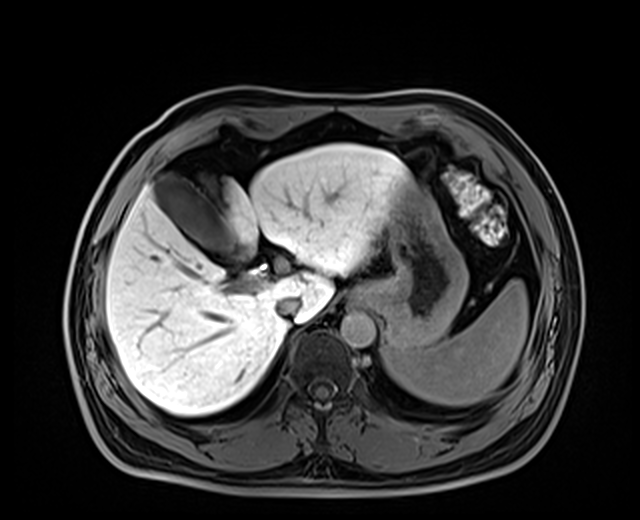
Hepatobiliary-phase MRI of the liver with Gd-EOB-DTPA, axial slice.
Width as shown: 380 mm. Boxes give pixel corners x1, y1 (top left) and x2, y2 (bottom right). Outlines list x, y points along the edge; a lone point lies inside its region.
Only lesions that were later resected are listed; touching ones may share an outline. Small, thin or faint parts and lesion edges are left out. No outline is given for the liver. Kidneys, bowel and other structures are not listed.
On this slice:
- Spleen: outline 516,284 521,284 525,290 521,347 507,373 487,393 471,401 438,399 437,395 418,391 415,385 394,375 388,363 388,350 427,352 455,342 458,336 463,336 481,322 484,314